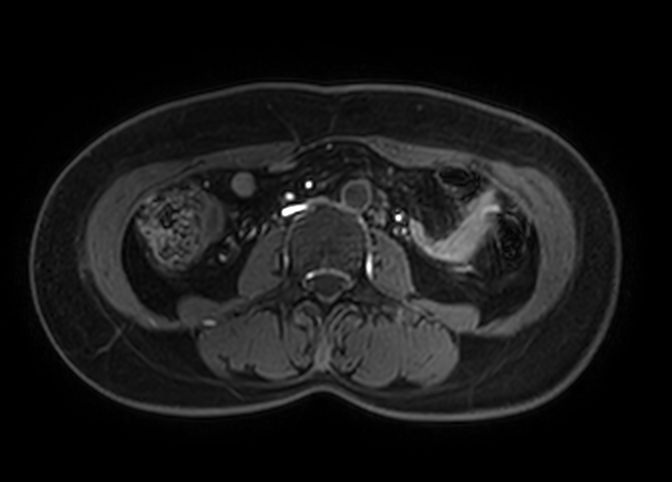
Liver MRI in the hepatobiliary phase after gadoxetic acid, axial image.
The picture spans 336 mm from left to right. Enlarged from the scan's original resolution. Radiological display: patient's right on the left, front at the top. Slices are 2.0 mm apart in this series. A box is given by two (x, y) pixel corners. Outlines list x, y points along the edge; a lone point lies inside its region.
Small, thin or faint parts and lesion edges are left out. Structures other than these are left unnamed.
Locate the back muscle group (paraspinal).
Right back muscle group (paraspinal): outline (258, 312) (315, 322) (303, 348) (311, 359) (291, 364) (293, 379) (266, 379) (251, 367) (222, 377) (202, 359) (196, 343) (202, 330). The left back muscle group (paraspinal) occupies outline (348, 316) (359, 316) (362, 322) (376, 316) (407, 318) (412, 324) (435, 322) (455, 340) (457, 361) (437, 383) (398, 375) (381, 387) (360, 385) (349, 371) (334, 367) (334, 360) (344, 357) (348, 334) (340, 326).